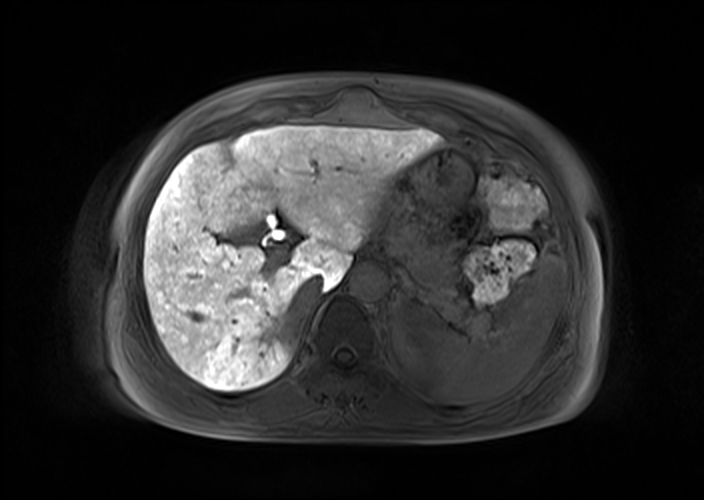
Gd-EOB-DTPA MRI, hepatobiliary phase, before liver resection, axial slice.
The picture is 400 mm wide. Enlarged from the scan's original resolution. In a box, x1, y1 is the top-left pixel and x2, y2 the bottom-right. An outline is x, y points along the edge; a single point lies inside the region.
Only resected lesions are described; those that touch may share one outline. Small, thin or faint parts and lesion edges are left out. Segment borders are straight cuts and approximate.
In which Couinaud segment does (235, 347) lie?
Segment 6.
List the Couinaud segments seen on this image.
Segments 1, 3, 4, 5 and 6.
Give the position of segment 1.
Outline 306,238 335,244 353,256 343,279 325,293 322,293 322,278 319,275 312,275 305,269 296,269 290,263 294,248.
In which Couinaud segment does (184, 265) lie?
Segment 5.
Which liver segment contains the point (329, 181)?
Segment 3.